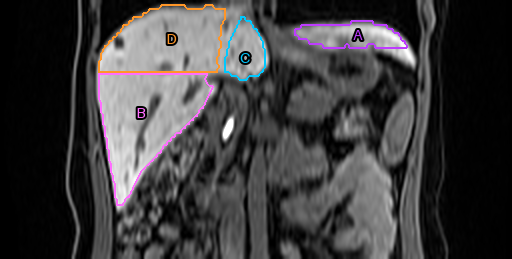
Gadoxetic acid (Gd-EOB-DTPA) enhanced liver MRI, hepatobiliary phase, coronal reformat, with regions outlined and lettered.
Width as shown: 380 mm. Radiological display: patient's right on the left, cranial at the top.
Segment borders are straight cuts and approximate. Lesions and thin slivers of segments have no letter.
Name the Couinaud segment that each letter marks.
A: segment II (left lateral section, superior)
B: segment V (right anterior section, inferior)
C: segment I (caudate lobe)
D: segment VIII (right anterior section, superior)